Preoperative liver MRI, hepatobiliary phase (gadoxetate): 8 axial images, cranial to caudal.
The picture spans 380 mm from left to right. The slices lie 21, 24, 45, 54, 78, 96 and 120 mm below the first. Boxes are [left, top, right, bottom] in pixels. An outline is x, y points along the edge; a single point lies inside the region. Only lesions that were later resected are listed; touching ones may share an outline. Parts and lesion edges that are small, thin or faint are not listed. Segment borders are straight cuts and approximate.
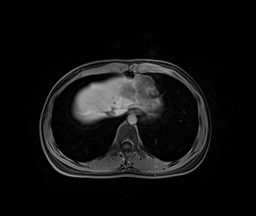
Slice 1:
Cuts segments I, II, IV, VII and VIII. Lesion 1 at [120, 77, 158, 100], in segment II, measuring 58 mm on this slice, hypointense to the surrounding liver.
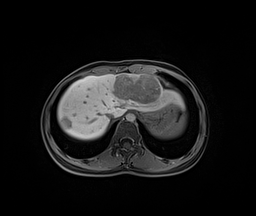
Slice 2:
Cuts segments I, II, IV, VII and VIII. Lesion 1 at [113, 74, 160, 103], lying in segment II with extension into segment IV, measuring 73 mm on this slice, darker than the surrounding parenchyma. Lesion 2 at [61, 116, 71, 128], in segment VII, 20 mm across on this slice, darker than the surrounding parenchyma.
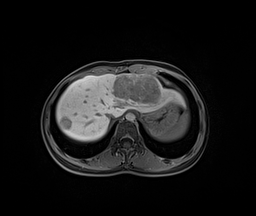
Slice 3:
Cuts segments I, II, IV, VII and VIII. Lesion 1 at [113, 74, 161, 105], located in segment II, extending into segment IV, 74 mm across on this slice, hypointense to the surrounding liver. Lesion 2 at [60, 117, 71, 129], located in segment VII, 21 mm across on this slice, hypointense to the surrounding liver.
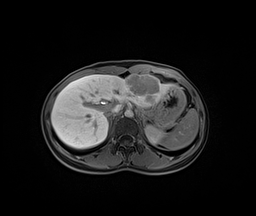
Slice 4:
Cuts segments III, IV, V and VI. Lesion 1 at [125, 75, 160, 103], located in segment III, 56 mm across on this slice.
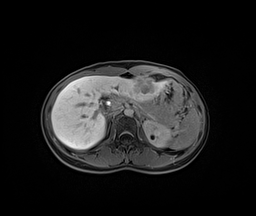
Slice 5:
Cuts segments III, IV, V and VI. Lesion 1 at [133, 76, 153, 94], in segment III, 36 mm across on this slice, hypointense to the surrounding liver.
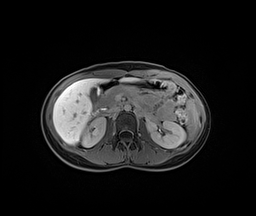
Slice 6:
Cuts segments III, IV, V and VI.
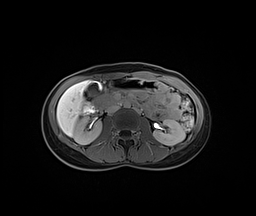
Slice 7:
Cuts the liver.
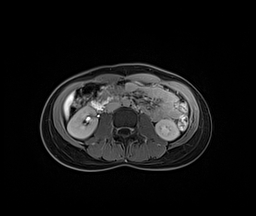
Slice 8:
Cuts the liver.
Impression: lesion 1 in segment II, partly also segment III, up to 75 mm across; lesion 2 in segment VII, up to 21 mm across; later resected.